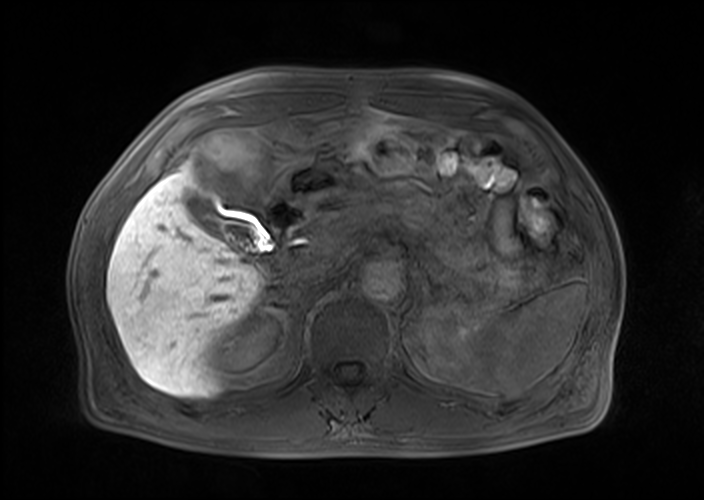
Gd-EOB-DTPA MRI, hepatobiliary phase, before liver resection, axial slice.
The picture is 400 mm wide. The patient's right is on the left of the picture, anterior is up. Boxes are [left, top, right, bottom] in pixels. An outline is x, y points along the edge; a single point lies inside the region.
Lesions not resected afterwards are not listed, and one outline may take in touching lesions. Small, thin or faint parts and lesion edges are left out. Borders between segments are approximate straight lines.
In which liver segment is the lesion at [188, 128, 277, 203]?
Segment IV.
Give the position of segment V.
Outline 156,184 181,200 189,221 219,240 240,264 251,268 261,278 261,285 257,291 245,295 116,327 106,291 110,258 132,210.
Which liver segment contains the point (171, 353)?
Segment VI.
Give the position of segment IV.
Outline 218,128 247,128 259,132 271,144 277,167 275,183 267,195 251,203 232,203 188,185 178,199 158,185 164,178 179,174 198,142.
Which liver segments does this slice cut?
Segments IV, V and VI.
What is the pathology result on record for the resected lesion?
Hepatocellular carcinoma.